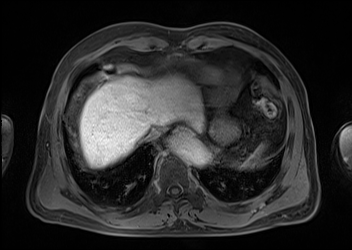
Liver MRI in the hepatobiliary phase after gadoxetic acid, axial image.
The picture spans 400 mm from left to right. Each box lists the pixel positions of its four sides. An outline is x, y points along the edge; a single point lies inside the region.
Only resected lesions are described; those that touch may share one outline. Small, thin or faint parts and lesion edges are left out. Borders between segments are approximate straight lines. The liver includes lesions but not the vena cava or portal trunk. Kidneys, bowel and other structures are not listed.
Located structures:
- Liver: outline (124, 77) (132, 77) (149, 84) (169, 77) (180, 77) (187, 81) (196, 89) (199, 96) (202, 116) (201, 132) (198, 133) (196, 128) (184, 119) (175, 119) (161, 124) (154, 122) (135, 140) (132, 147) (125, 154) (101, 166) (91, 165) (85, 156) (81, 142) (80, 123) (84, 107) (90, 97) (98, 89) (107, 83)
No lesion that was later resected is cut by this slice.